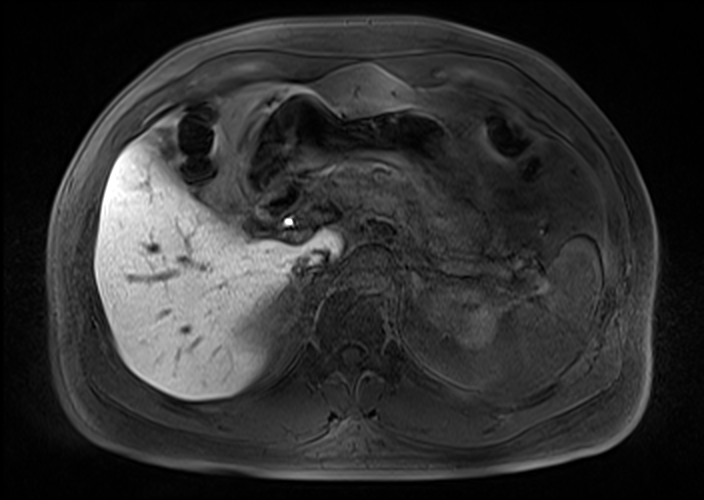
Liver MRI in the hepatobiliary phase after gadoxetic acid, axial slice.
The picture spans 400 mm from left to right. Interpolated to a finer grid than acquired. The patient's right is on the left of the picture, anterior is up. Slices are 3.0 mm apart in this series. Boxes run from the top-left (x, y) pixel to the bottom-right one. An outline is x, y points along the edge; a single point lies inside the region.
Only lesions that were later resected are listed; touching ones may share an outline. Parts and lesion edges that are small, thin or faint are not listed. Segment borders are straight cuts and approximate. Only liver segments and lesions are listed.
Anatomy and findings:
- Segment I: outline 322,228 341,234 343,249 339,257 333,261 330,261 330,252 327,249 314,249 313,251 304,251 302,249 302,246
- Segment V: outline 136,140 143,140 190,196 217,214 244,240 281,240 284,244 299,246 301,251 287,275 112,329 106,319 94,271 98,210 112,166
- Segment VI: outline 282,278 287,278 289,285 273,298 259,320 259,327 271,338 263,367 247,385 223,399 182,399 150,385 124,361 116,345 114,328
No resected lesion lies on this slice.